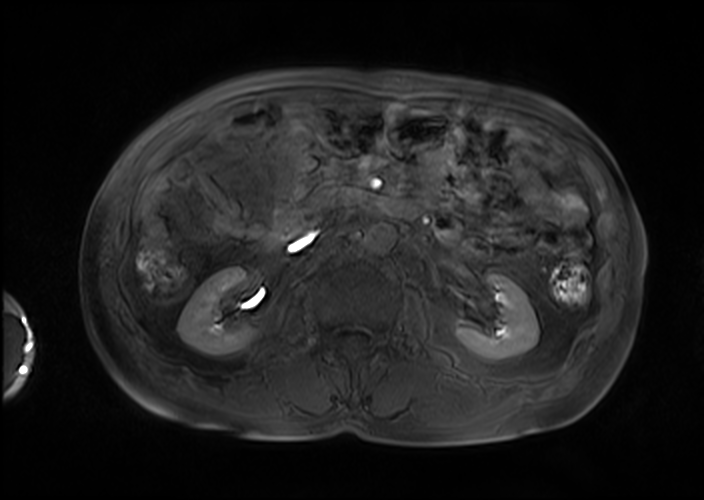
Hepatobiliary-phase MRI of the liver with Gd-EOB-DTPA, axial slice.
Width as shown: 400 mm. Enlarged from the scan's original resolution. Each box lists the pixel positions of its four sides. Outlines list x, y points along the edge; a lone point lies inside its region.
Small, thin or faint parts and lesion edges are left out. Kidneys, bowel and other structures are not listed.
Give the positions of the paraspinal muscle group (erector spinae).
Right paraspinal muscle group (erector spinae): (301, 383). Left paraspinal muscle group (erector spinae): left=362, top=360, right=489, bottom=423.